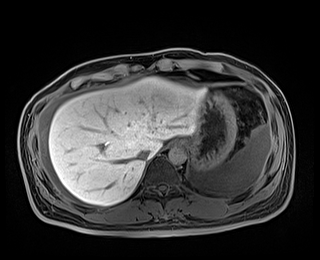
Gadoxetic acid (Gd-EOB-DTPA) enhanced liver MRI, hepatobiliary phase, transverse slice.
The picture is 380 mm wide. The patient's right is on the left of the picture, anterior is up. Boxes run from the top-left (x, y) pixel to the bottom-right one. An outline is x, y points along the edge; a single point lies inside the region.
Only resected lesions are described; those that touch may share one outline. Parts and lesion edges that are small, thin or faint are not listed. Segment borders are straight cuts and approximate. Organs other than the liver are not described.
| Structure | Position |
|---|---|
| segment I | (152, 146) |
| segment II | (171, 109) |
| segment IV | (122, 110) |
| segment VII | (104, 183) |
| segment VIII | (75, 138) |
No lesion that was later resected is cut by this slice.